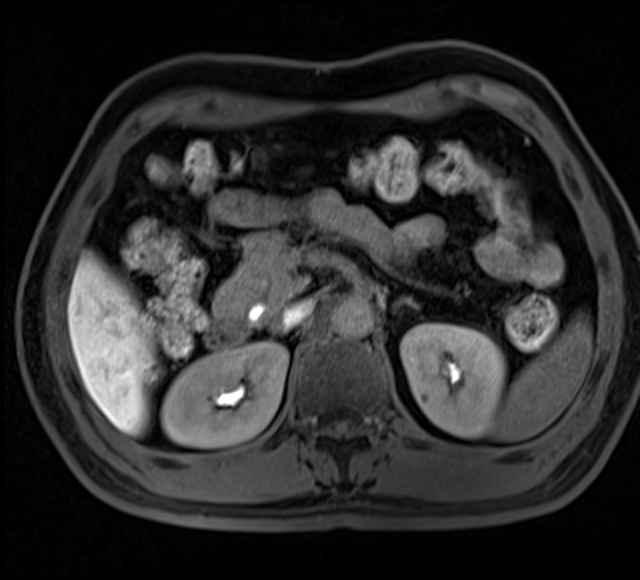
Gadoxetic acid (Gd-EOB-DTPA) enhanced liver MRI, hepatobiliary phase, axial slice.
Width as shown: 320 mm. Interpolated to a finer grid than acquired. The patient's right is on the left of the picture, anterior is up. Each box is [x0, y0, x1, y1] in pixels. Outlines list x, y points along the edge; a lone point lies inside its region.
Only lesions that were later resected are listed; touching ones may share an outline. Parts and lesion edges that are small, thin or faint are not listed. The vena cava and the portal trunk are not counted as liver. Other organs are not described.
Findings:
- Liver: [68, 256, 145, 433]
- Spleen: outline 576,318 585,320 589,328 589,359 571,399 537,433 524,435 523,439 502,439 496,433 496,420 500,419 502,402 506,401 514,378 526,366 535,364
- Right paraspinal muscle group (erector spinae): [162, 434, 335, 503]
- Left paraspinal muscle group (erector spinae): [352, 448, 535, 501]
This slice passes through no resected lesion.